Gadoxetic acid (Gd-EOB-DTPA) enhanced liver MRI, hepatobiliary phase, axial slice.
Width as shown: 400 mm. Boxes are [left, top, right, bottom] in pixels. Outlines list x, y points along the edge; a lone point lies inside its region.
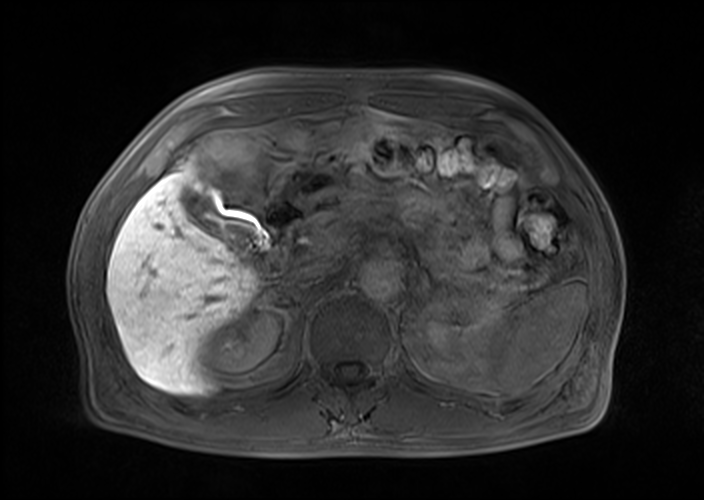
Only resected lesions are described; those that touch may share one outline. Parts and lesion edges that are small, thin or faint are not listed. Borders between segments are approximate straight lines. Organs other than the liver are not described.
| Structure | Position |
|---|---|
| S4 | outline 224,130 265,134 267,143 261,150 263,175 255,189 230,191 217,185 184,181 179,197 176,197 158,185 166,176 182,173 202,138 |
| S5 | outline 156,184 179,198 187,221 217,240 255,278 255,291 116,327 106,289 110,256 130,212 |
| S6 | outline 252,292 241,309 212,329 199,346 199,369 209,384 203,393 166,391 142,379 130,363 118,333 120,326 |
| hepatic lesion | outline 224,130 265,134 267,143 261,150 263,175 261,183 255,189 226,189 219,181 206,175 200,160 194,155 194,150 202,138 212,132; located in S4; measuring 43 mm on this slice; hypointense to the surrounding liver |